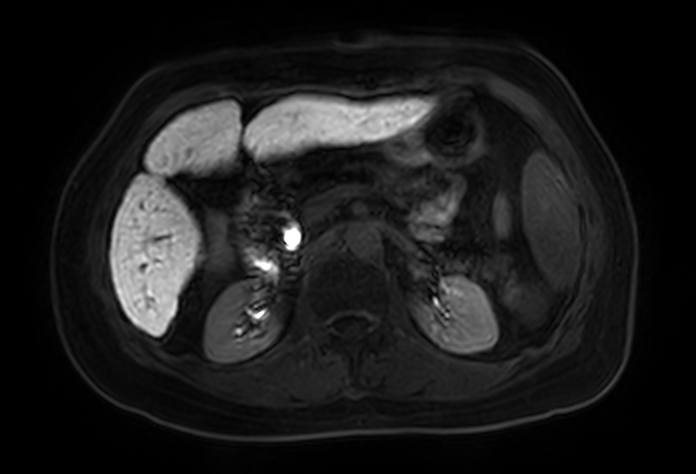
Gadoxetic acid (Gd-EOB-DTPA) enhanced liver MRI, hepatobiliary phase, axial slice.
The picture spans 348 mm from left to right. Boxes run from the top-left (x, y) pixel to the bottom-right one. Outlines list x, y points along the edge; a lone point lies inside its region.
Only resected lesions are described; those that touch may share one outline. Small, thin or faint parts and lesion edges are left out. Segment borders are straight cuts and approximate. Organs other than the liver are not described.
S3 occupies (242, 96) to (437, 157). S4 is seen at (146, 100) to (241, 173). S5: (110, 152) to (201, 259). S6: (112, 260) to (193, 335).